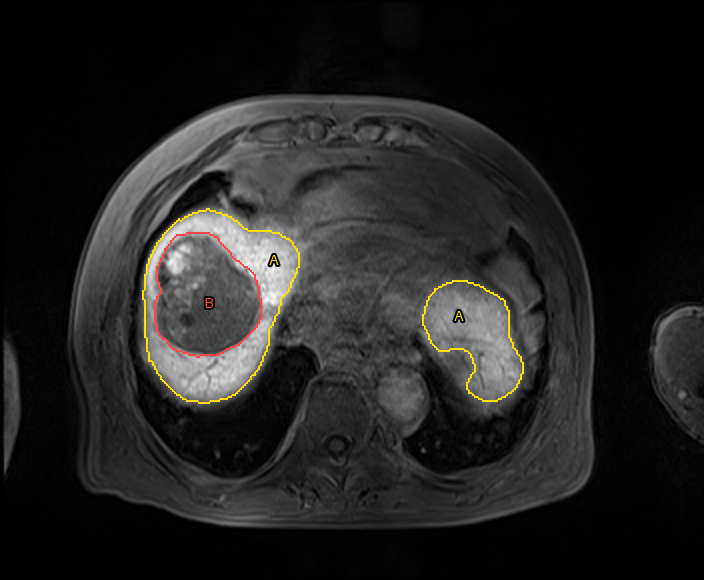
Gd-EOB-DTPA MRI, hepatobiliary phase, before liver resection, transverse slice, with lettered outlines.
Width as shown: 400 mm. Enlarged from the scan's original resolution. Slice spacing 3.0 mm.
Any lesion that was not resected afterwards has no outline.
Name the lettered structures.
A: liver
B: liver lesion (later resected)